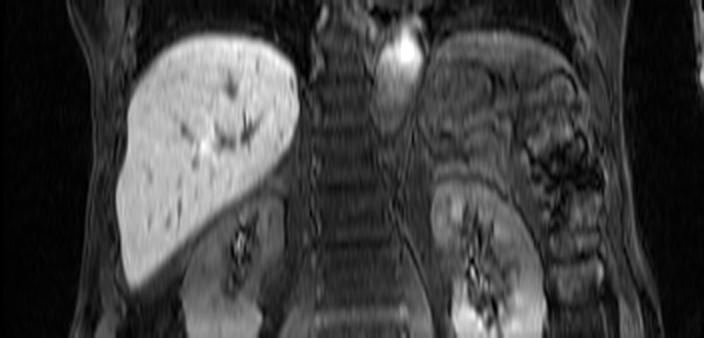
Liver MRI in the hepatobiliary phase after gadoxetic acid, coronal reformat.
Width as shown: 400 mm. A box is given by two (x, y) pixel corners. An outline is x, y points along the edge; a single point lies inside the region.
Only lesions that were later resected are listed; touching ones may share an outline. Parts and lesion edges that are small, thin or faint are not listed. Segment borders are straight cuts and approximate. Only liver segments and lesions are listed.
S6 lies at (171, 182). S7 lies at (224, 81).
This slice passes through no resected lesion.